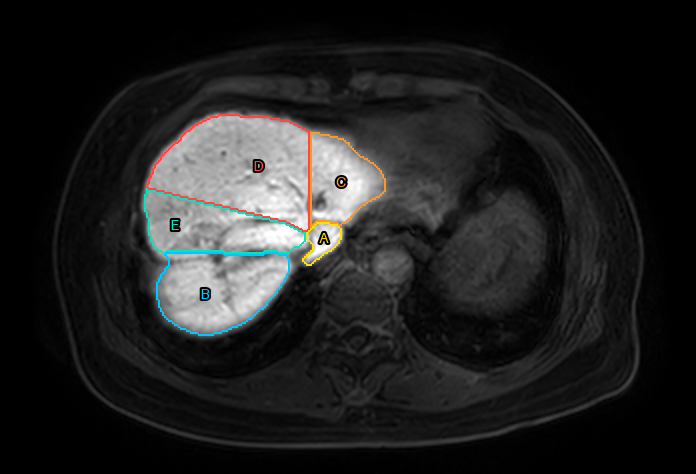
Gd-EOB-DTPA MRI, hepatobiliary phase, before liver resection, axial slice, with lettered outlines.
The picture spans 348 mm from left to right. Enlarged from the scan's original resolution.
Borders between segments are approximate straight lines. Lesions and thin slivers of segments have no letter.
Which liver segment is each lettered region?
A: segment 1
B: segment 7
C: segment 2
D: segment 4
E: segment 8